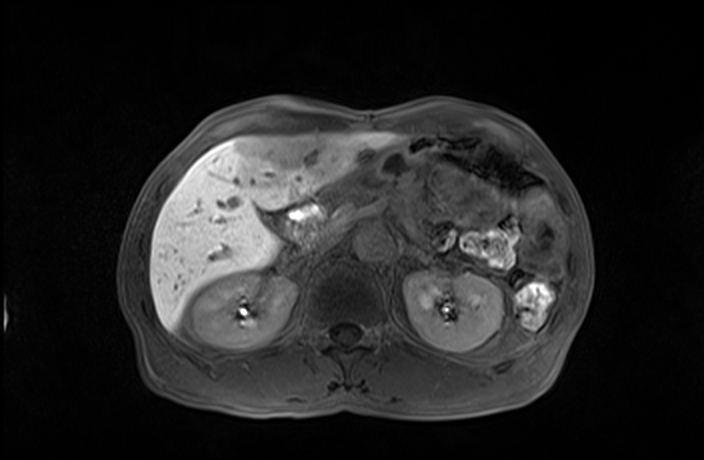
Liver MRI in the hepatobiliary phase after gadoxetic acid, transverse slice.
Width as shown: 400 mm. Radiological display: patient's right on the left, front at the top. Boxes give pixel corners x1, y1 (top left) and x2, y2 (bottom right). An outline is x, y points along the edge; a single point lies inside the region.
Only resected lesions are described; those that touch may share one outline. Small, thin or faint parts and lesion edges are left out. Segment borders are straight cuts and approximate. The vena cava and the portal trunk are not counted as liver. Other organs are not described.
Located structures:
- Liver: outline 346,132 393,132 399,134 399,143 356,151 353,169 343,179 318,187 313,195 304,195 269,211 256,203 261,223 281,240 275,261 261,269 236,271 208,281 191,294 175,331 168,331 158,321 150,297 150,240 164,200 190,166 208,150 242,134 317,138 322,134
- Right back muscle group (paraspinal): x1=216 y1=344 x2=341 y2=401
- Left back muscle group (paraspinal): x1=352 y1=348 x2=487 y2=403
This slice passes through no resected lesion.